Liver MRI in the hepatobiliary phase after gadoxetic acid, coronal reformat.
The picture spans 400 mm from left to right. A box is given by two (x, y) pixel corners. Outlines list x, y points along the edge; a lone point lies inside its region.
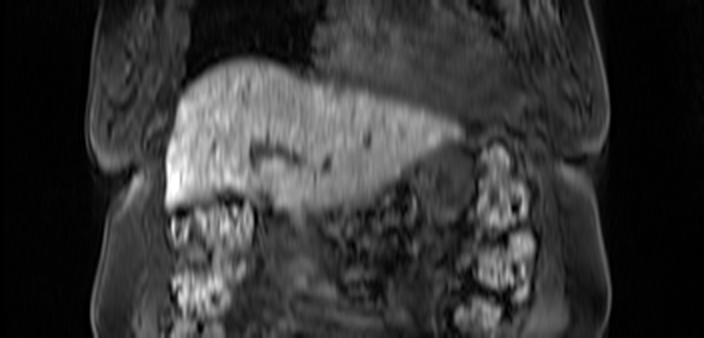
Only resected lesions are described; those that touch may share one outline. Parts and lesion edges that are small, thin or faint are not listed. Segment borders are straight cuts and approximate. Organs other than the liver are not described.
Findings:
- Couinaud segment II: outline (321, 79) (399, 100) (430, 100) (454, 116) (465, 135) (424, 153) (286, 152) (305, 132) (330, 120) (322, 109) (326, 91)
- Couinaud segment III: outline (281, 153) (423, 157) (405, 168) (396, 184) (375, 189) (372, 200) (347, 200) (346, 210) (253, 205) (264, 199) (258, 189) (248, 189) (258, 159)
- Couinaud segment IV: outline (233, 53) (266, 53) (305, 79) (318, 79) (325, 91) (321, 109) (329, 120) (305, 131) (279, 157) (259, 157) (247, 189) (221, 189) (214, 200) (198, 205) (166, 205) (170, 180) (164, 154) (178, 101) (201, 69)